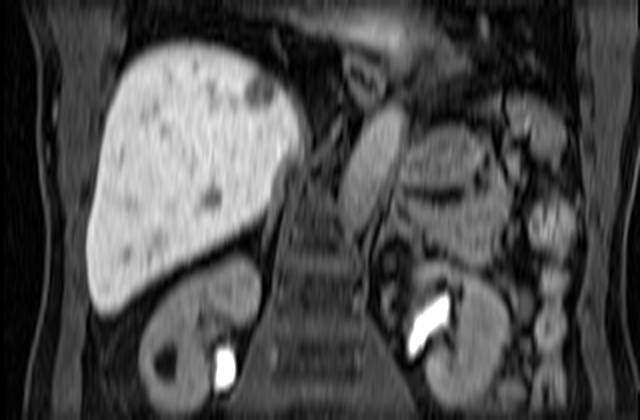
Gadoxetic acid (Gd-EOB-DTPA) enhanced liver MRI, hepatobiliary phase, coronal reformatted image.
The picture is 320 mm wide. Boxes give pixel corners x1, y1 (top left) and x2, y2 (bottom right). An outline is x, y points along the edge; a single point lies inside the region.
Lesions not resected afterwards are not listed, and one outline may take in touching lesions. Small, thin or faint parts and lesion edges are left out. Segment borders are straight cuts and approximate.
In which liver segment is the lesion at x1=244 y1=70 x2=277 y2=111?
Segment 7.
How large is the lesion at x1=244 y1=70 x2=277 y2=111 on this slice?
About 22 mm.
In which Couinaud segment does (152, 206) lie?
Segment 6.
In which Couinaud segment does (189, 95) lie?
Segment 7.
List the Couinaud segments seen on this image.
Segments 6 and 7.
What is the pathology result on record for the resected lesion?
Hepatocellular carcinoma.